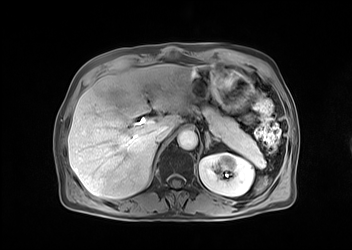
Hepatobiliary-phase MRI of the liver with Gd-EOB-DTPA, transverse slice.
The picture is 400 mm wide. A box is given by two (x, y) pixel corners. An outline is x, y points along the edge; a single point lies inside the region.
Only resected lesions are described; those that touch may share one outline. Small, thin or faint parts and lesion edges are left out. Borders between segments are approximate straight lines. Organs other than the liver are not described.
{"segment 3": "outline (165, 64) (186, 68) (193, 72) (193, 76) (189, 81) (179, 104) (160, 107) (157, 106) (154, 101) (147, 68)", "segment 4": "outline (139, 68) (146, 68) (149, 82) (150, 88) (143, 94) (150, 109) (147, 113) (137, 116) (89, 90) (98, 80) (105, 76) (118, 75)", "segment 5": "outline (88, 90) (136, 116) (132, 117) (131, 121) (129, 121) (126, 125) (126, 131) (132, 138) (137, 135) (155, 132) (154, 140) (70, 161) (68, 137) (73, 122) (74, 112) (79, 99)", "segment 6": "outline (153, 141) (154, 141) (154, 151) (146, 183) (138, 191) (124, 197) (113, 198) (92, 193) (83, 184) (70, 164) (72, 161)"}
This slice passes through no resected lesion.